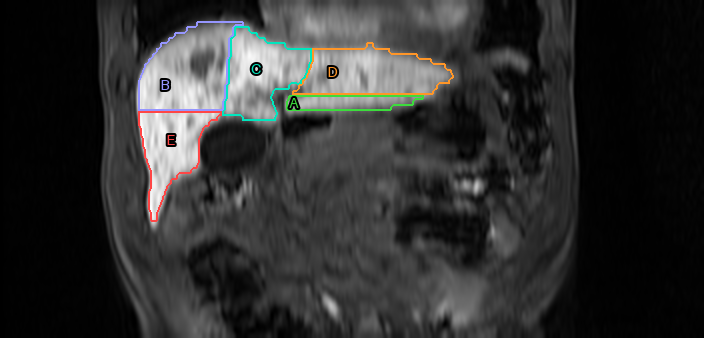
Hepatobiliary-phase MRI of the liver with Gd-EOB-DTPA, coronal reconstruction from the axial series, with regions outlined and lettered.
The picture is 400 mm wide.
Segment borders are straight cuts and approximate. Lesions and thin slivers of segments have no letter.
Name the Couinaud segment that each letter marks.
A: S3
B: S8
C: S4
D: S2
E: S5